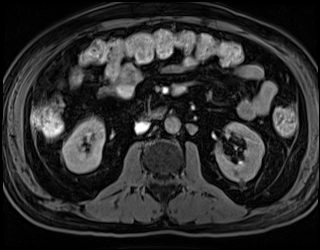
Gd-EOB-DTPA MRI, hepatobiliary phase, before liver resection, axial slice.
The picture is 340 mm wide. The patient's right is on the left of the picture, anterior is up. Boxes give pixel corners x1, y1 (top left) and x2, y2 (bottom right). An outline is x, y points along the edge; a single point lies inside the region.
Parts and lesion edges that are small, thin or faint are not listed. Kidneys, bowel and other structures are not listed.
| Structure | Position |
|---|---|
| right paraspinal muscle group | x1=86 y1=192 x2=160 y2=222 |
| left paraspinal muscle group | x1=169 y1=191 x2=245 y2=221 |